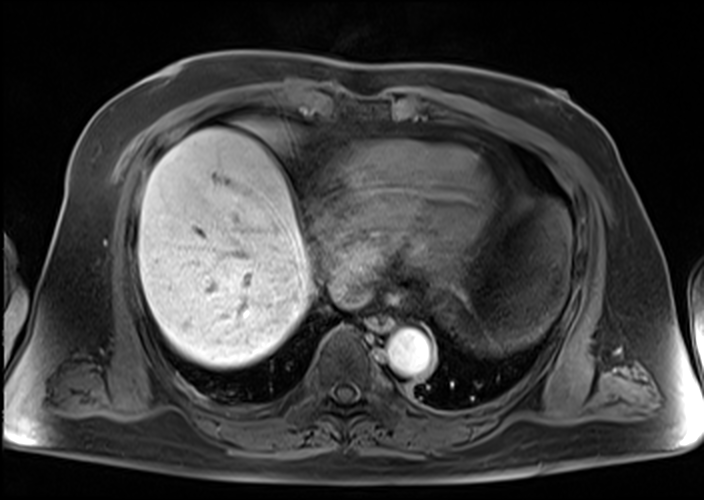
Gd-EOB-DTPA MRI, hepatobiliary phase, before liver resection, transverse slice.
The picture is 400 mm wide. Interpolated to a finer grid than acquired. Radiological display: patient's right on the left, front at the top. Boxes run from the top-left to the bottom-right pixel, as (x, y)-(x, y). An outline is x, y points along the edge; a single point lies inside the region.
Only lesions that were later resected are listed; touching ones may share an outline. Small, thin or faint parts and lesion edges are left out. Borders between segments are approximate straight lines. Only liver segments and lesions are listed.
{"S4": "outline (206, 130) (235, 132) (251, 140) (271, 158) (283, 178) (295, 212) (301, 247) (156, 169) (168, 152) (190, 136)", "S7": "outline (302, 300) (307, 302) (307, 309) (275, 349) (241, 365) (208, 365) (178, 349) (160, 327)", "S8": "outline (154, 168) (303, 248) (307, 264) (305, 299) (158, 325) (140, 279) (138, 253) (142, 192)"}
No resected lesion lies on this slice.